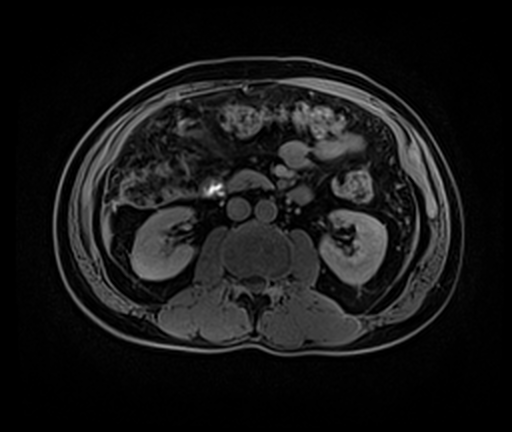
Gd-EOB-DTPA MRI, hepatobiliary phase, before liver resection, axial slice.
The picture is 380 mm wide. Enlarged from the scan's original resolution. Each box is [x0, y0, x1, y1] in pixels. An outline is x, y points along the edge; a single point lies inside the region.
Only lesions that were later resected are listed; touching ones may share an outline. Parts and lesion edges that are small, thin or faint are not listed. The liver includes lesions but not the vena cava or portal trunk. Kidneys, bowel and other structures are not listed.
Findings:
- Liver: [102, 214, 111, 251]
- Right paraspinal musculature: [158, 302, 249, 341]
- Left paraspinal musculature: [262, 302, 361, 347]
This slice passes through no resected lesion.